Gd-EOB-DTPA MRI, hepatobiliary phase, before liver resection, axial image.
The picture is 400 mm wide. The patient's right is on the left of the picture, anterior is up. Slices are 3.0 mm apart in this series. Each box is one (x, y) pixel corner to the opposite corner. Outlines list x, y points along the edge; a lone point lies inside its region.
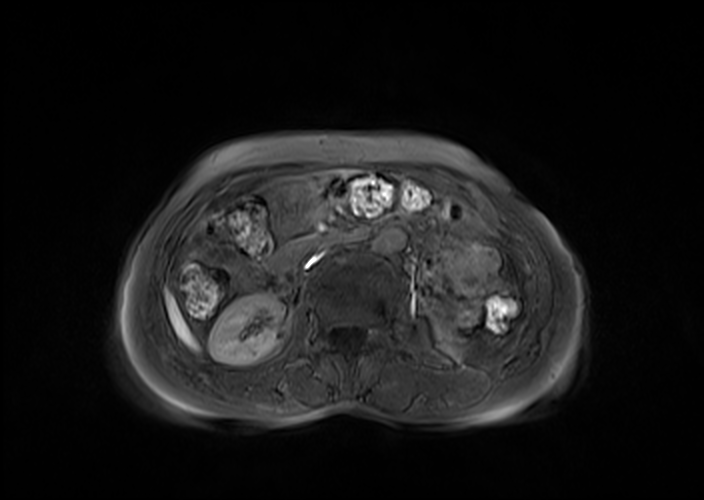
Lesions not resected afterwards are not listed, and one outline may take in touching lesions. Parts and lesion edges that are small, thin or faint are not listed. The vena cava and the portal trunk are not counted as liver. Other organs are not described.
The liver lies at outline 168,292 171,292 171,297 179,306 181,317 185,320 187,327 193,334 193,337 197,340 197,345 195,347 188,345 176,333 176,330 172,325 170,312 166,307 166,294. The right paraspinal muscle group is seen at (255, 390). The left paraspinal muscle group lies at (360, 354) to (487, 411).
No resected lesion lies on this slice.